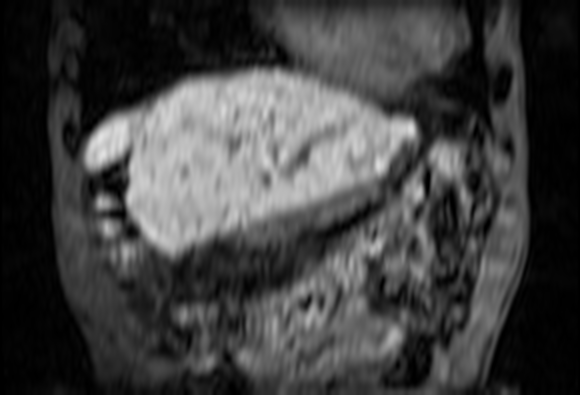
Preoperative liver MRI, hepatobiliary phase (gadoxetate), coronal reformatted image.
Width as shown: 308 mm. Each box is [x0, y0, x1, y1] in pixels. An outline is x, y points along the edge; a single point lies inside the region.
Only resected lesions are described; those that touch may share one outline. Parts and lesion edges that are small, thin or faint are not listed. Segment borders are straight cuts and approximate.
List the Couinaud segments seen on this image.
Segments II, III and IV.
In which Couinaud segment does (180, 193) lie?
Segment III (left lateral section, inferior).
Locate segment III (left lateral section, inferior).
[128, 144, 395, 256].
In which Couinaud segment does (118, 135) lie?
Segment IV (left medial section).